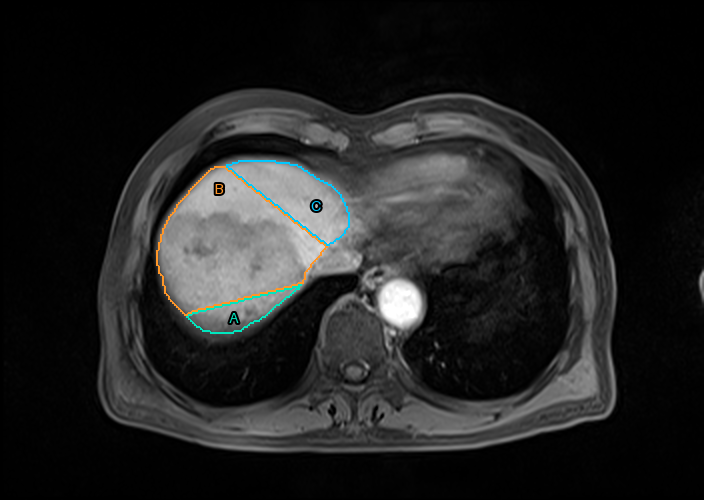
Gadoxetic acid (Gd-EOB-DTPA) enhanced liver MRI, hepatobiliary phase, axial image, with lettered outlines.
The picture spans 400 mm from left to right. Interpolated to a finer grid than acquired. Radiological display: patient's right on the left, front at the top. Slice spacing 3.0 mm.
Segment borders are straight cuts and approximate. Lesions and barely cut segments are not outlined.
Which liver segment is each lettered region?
A: Couinaud segment VII
B: Couinaud segment VIII
C: Couinaud segment IV